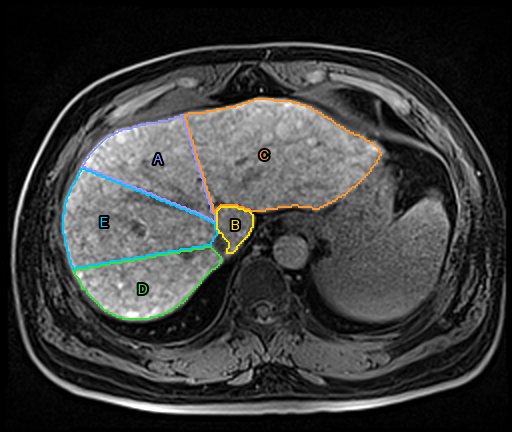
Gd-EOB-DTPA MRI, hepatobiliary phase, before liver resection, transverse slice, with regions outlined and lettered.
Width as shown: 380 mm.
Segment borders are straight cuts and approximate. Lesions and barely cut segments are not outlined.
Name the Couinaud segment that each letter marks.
A: segment IV (left medial section)
B: segment I (caudate lobe)
C: segment II (left lateral section, superior)
D: segment VII (right posterior section, superior)
E: segment VIII (right anterior section, superior)